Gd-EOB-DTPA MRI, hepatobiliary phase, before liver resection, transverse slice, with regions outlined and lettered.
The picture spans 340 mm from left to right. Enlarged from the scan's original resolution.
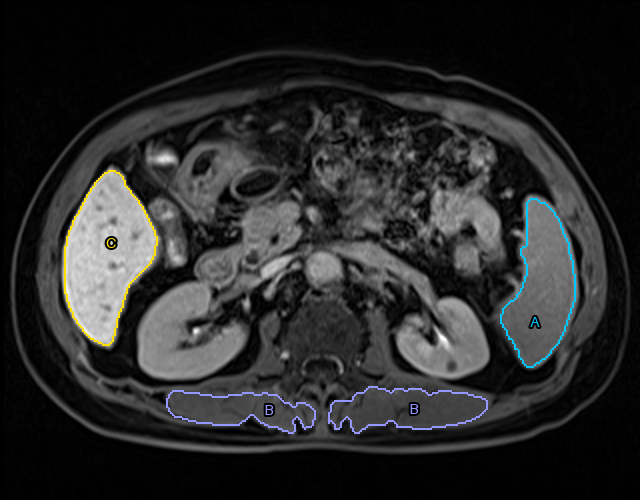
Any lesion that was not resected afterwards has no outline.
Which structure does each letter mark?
A: spleen
B: paraspinal musculature
C: liver